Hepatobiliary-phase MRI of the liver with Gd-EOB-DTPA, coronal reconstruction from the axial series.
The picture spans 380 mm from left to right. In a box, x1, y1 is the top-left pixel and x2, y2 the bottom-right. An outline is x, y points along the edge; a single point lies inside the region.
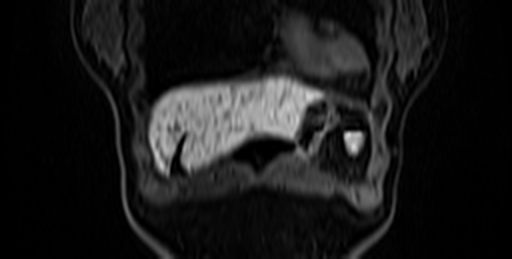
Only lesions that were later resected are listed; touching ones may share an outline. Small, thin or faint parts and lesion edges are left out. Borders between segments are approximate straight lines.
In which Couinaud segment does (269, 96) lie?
S2.
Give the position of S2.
Outline 277,74 283,78 290,78 292,82 300,82 302,86 310,86 312,90 318,90 319,97 308,102 301,114 190,114 201,86 211,86 213,82 257,82 259,78 274,78.
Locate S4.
Outline 179,86 198,86 199,89 185,131 181,132 169,153 175,159 161,172 162,165 156,163 160,157 150,142 152,112 162,95.
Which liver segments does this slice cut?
S2, S3 and S4.
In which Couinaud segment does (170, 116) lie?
S4.
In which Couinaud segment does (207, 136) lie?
S3.